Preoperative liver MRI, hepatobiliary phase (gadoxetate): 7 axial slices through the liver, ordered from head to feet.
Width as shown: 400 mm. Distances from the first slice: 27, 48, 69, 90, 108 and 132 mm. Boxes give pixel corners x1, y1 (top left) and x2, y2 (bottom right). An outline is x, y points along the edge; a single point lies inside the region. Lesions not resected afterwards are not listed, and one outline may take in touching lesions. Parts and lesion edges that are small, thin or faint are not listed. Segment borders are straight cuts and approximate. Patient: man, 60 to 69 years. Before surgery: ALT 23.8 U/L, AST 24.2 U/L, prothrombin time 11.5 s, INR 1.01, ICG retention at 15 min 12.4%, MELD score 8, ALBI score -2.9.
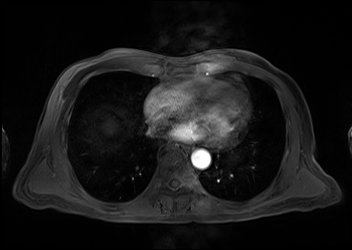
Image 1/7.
Cuts segment VIII.
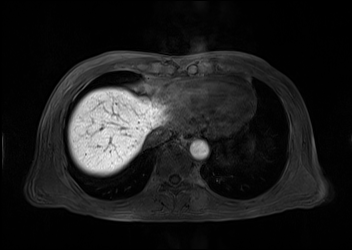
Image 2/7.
Cuts segments II, IV, VII and VIII.
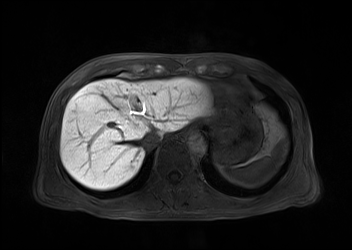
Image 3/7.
Cuts segments II, IV, VII and VIII.
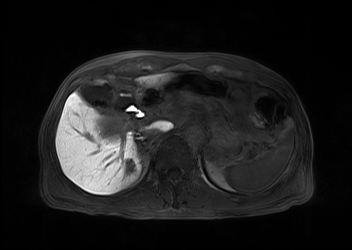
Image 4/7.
Cuts segments I, III, V and VI. Focal liver lesion at x1=96 y1=112 x2=130 y2=138, lying in segment V, measuring 41 mm on this slice, hypointense relative to the liver.
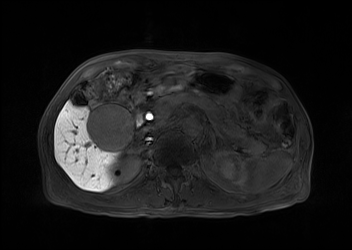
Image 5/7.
Cuts segments V and VI. Focal liver lesion at x1=86 y1=104 x2=134 y2=153, lying in segment V with extension into segment VI, measuring 60 mm on this slice, hypointense to the surrounding liver.
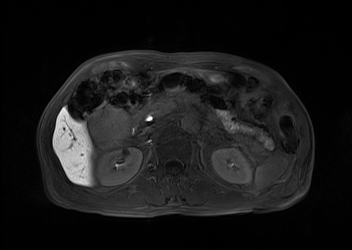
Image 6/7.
Cuts segments V and VI. Focal liver lesion at x1=91 y1=106 x2=129 y2=146, in segment V, 48 mm across on this slice, hypointense to the surrounding liver.
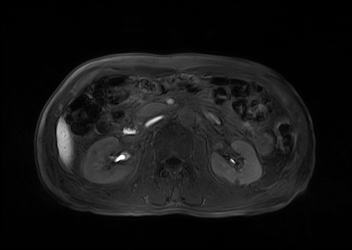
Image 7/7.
Cuts the liver.
Summary: focal liver lesion in segment V with extension into segment VI, up to 60 mm across; later resected. Pathology result on record: hepatocellular carcinoma.
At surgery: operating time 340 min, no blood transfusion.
Outcome: no grade B/C post-hepatectomy liver failure.